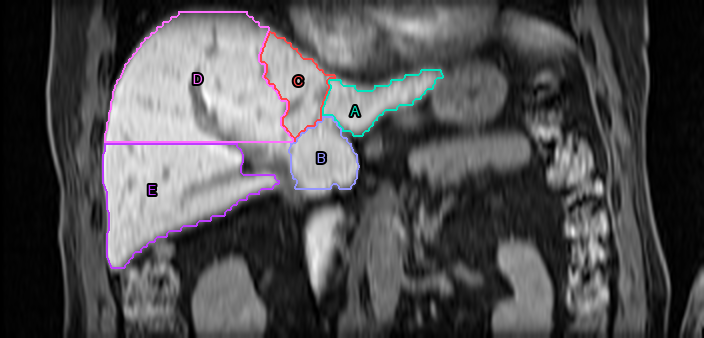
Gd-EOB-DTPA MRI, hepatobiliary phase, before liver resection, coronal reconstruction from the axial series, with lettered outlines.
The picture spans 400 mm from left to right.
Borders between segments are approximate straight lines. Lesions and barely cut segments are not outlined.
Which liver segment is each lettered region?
A: segment II
B: segment I
C: segment IV
D: segment VIII
E: segment V